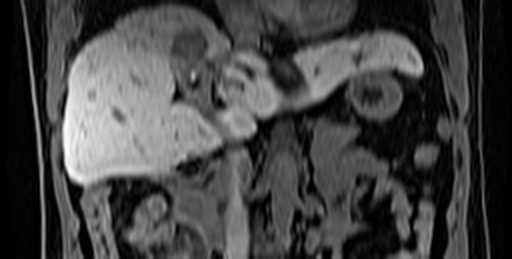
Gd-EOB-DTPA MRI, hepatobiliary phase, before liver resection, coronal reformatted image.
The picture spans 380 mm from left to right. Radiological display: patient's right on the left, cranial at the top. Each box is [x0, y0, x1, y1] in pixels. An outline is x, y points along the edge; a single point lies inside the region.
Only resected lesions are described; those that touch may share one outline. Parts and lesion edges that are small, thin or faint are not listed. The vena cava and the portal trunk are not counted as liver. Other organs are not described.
Liver: box [62, 4, 425, 181]. The spleen lies at outline 439,117 446,117 447,118 447,124 451,130 451,132 449,134 449,136 448,137 439,137 438,136 438,134 436,132 436,130 438,128 438,118. The lesion is seen at outline 181,28 202,28 209,37 207,51 203,59 198,60 196,64 191,64 187,56 170,55 172,37 and outline 170,65 187,65 189,71 188,72 171,72 and outline 179,77 194,77 195,79 190,84 179,84 178,83, 32 mm across on this slice (largest piece), hypointense to the surrounding liver.